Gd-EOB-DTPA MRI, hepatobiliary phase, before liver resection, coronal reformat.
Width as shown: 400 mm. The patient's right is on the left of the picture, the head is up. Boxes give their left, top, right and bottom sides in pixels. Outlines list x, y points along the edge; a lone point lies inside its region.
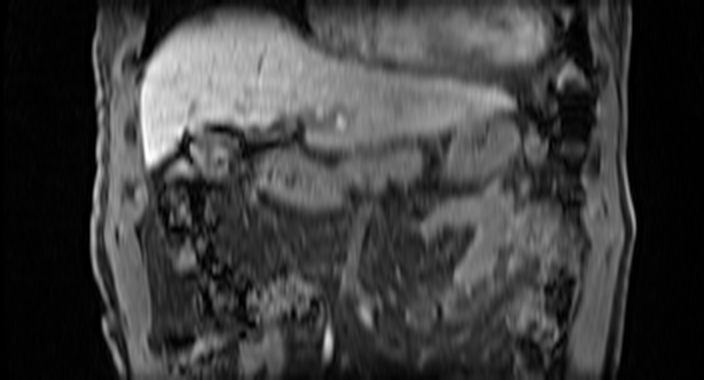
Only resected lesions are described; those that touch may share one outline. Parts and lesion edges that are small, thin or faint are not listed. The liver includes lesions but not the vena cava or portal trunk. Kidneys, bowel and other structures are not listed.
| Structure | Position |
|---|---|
| liver | outline (221, 5) (275, 11) (311, 53) (345, 69) (462, 74) (493, 90) (508, 90) (513, 109) (473, 115) (444, 131) (357, 141) (344, 152) (309, 152) (306, 133) (312, 128) (304, 120) (281, 120) (278, 126) (207, 120) (204, 126) (183, 126) (181, 141) (160, 163) (145, 168) (138, 106) (150, 54) (173, 26) |
No lesion that was later resected is cut by this slice.